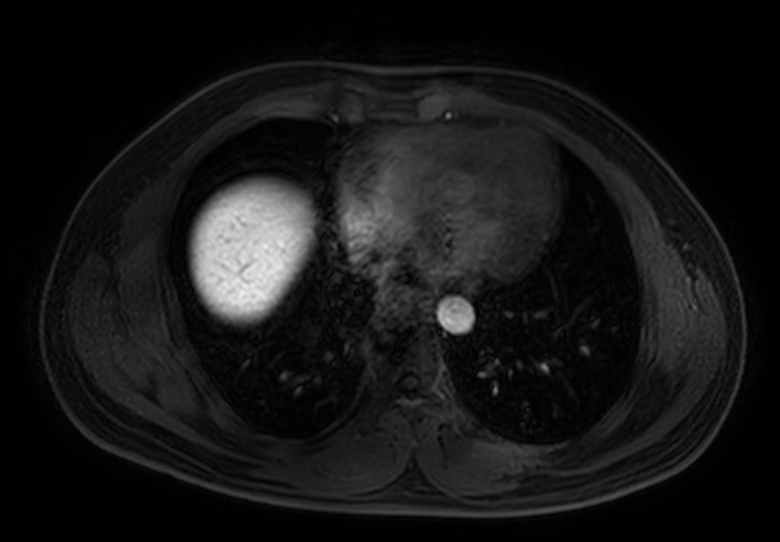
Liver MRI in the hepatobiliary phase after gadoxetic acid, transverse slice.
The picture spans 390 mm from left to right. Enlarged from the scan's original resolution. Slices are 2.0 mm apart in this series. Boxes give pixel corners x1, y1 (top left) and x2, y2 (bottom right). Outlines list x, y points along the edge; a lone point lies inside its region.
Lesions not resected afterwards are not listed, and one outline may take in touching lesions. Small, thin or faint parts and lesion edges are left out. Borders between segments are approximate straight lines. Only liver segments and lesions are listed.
{"S7": "(242, 299)", "S8": "(254, 231)"}
No lesion that was later resected is cut by this slice.